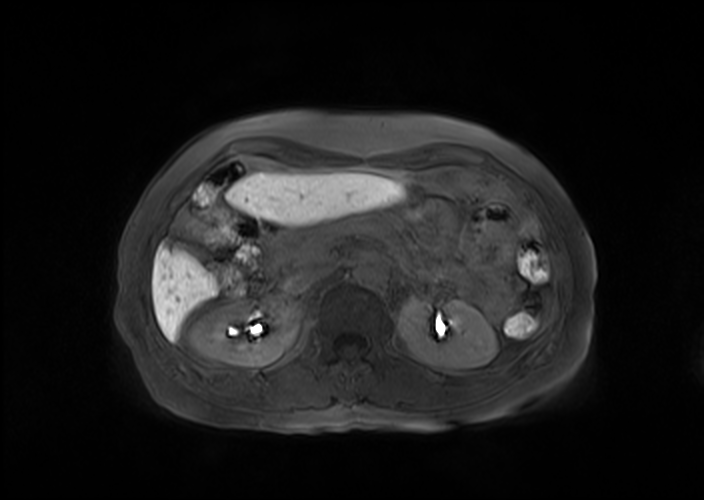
Preoperative liver MRI, hepatobiliary phase (gadoxetate), axial image.
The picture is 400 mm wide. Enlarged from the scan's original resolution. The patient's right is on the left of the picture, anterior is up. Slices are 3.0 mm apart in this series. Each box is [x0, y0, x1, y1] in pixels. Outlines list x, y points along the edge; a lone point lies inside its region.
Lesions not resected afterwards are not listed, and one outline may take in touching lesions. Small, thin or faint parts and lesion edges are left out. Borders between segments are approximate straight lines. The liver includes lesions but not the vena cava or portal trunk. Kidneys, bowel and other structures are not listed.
The liver lies at outline 158,250 179,252 193,258 215,284 215,293 200,299 183,316 173,339 162,331 154,307 152,274 and outline 256,174 367,174 397,182 403,188 403,195 399,201 371,209 350,211 309,223 282,223 248,213 226,199 226,192 234,184. Right paraspinal muscle group: (298, 387). The left paraspinal muscle group lies at (399, 386).
No resected lesion lies on this slice.